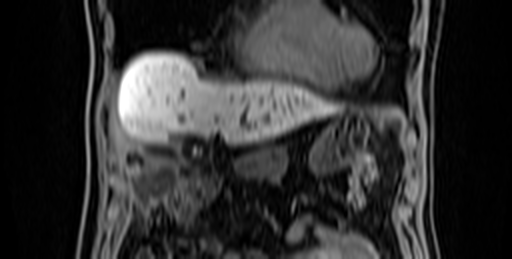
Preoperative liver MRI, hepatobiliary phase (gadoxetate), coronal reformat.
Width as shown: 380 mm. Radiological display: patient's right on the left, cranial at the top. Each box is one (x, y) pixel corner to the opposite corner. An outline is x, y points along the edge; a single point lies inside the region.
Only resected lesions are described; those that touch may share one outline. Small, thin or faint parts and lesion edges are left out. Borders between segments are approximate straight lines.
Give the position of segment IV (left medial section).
Outline 152,49 181,53 197,69 197,77 227,82 218,137 166,133 168,141 140,140 130,102.
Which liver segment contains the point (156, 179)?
Segment V (right anterior section, inferior).
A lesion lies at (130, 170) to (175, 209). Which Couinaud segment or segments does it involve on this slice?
Segment V.
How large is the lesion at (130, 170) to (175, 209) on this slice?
About 33 mm.
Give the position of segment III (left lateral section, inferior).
Outline 221,109 343,109 343,112 341,116 317,116 307,124 299,124 288,133 282,133 278,141 260,141 258,145 225,145 220,136.
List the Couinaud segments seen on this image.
Segments II, III, IV, V and VIII.